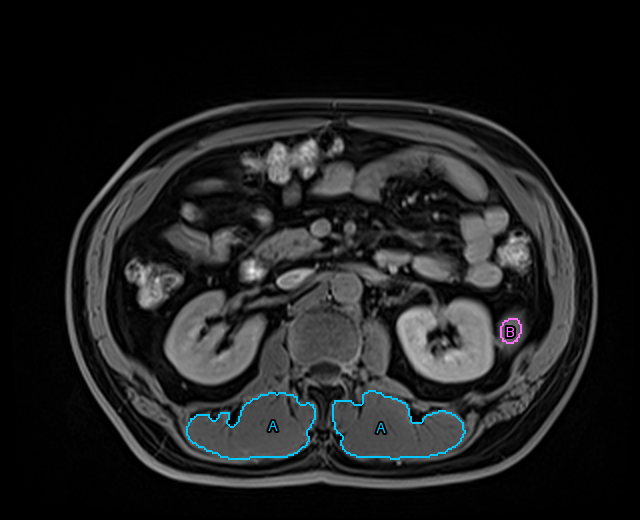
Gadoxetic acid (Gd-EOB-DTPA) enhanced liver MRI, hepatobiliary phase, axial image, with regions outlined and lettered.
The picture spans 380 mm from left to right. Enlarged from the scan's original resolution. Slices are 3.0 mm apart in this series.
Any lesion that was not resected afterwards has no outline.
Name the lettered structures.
A: paraspinal musculature
B: spleen